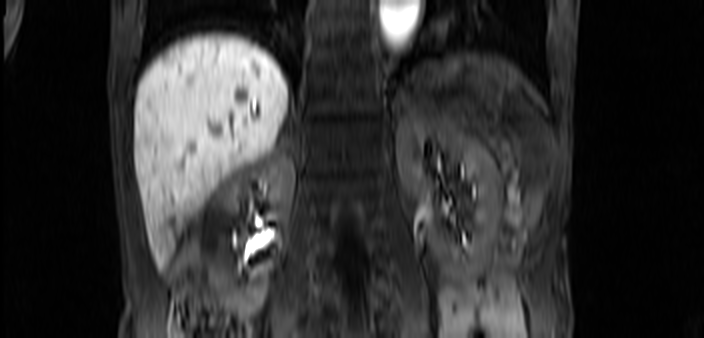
Gadoxetic acid (Gd-EOB-DTPA) enhanced liver MRI, hepatobiliary phase, coronal reconstruction from the axial series.
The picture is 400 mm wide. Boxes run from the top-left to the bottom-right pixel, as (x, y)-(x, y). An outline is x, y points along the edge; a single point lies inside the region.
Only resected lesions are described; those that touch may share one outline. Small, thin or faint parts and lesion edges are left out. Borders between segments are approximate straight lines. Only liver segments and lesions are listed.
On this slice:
- Segment VI: (176, 167)
- Segment VII: (215, 81)